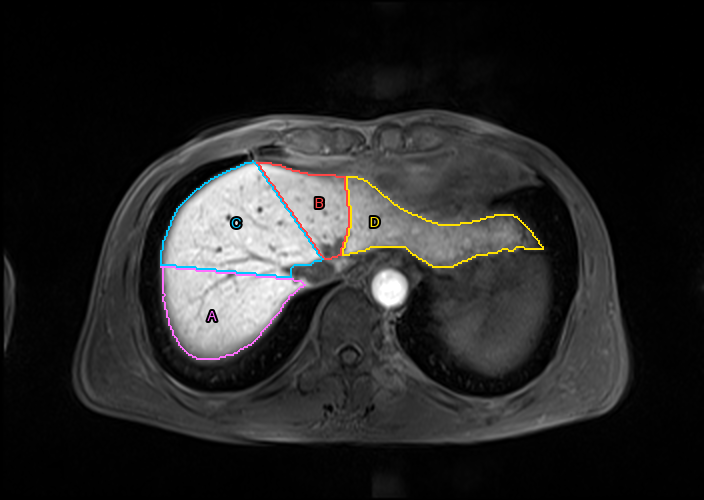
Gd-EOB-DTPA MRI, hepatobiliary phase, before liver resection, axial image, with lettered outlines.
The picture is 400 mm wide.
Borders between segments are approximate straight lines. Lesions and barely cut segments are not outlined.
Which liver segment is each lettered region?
A: segment VII
B: segment IV
C: segment VIII
D: segment II